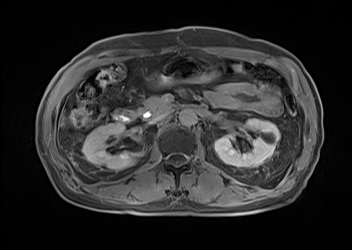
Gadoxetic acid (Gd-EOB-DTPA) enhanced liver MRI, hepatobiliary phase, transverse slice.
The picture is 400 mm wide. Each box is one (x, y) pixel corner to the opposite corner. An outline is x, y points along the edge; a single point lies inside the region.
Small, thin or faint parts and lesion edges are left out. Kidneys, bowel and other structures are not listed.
The right paraspinal muscle group (erector spinae) lies at (102, 172) to (173, 202). The left paraspinal muscle group (erector spinae) lies at (182, 174) to (247, 205).